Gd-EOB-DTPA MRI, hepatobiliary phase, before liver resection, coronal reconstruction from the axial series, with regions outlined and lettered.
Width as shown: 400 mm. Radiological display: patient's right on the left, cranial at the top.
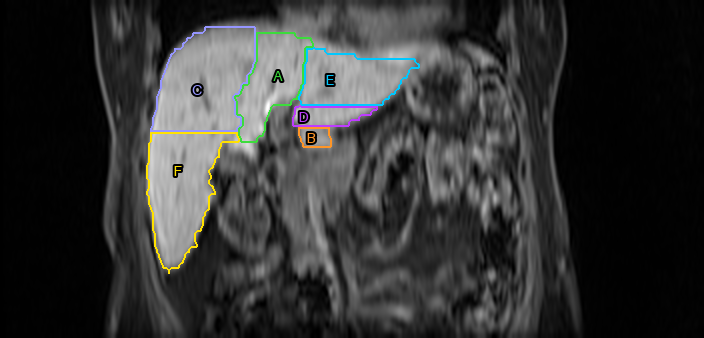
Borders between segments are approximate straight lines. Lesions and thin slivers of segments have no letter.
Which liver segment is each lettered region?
A: segment IV (left medial section)
B: segment I (caudate lobe)
C: segment VIII (right anterior section, superior)
D: segment III (left lateral section, inferior)
E: segment II (left lateral section, superior)
F: segment V (right anterior section, inferior)